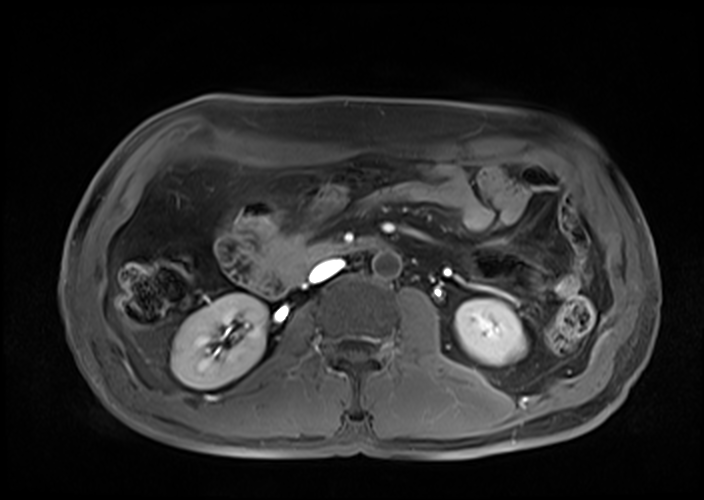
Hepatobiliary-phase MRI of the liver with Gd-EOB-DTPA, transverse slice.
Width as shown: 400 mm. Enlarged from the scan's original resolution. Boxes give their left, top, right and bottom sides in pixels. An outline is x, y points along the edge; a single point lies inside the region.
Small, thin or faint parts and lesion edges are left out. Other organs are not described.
Anatomy and findings:
- Right back muscle group (paraspinal): outline (318, 374) (339, 374) (347, 384) (347, 403) (339, 414) (337, 427) (327, 435) (256, 435) (210, 427) (198, 419) (200, 408) (221, 406) (253, 396) (280, 378)
- Left back muscle group (paraspinal): outline (398, 362) (417, 364) (434, 378) (497, 392) (511, 402) (511, 411) (487, 425) (453, 435) (376, 435) (372, 429) (372, 416) (364, 405) (366, 382) (372, 376) (389, 374)